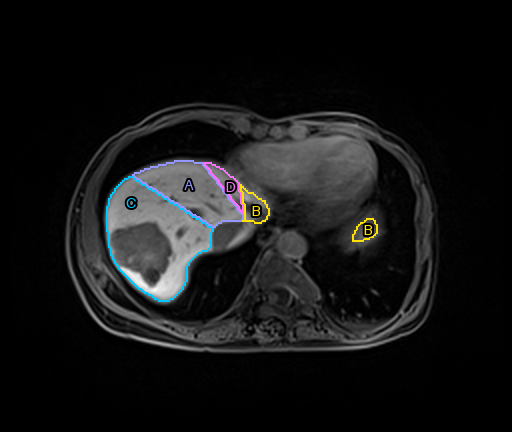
Liver MRI in the hepatobiliary phase after gadoxetic acid, axial slice, with regions outlined and lettered.
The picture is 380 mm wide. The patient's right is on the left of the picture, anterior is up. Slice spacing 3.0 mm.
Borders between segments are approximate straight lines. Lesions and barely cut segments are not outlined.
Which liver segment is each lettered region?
A: S8
B: S2
C: S7
D: S4